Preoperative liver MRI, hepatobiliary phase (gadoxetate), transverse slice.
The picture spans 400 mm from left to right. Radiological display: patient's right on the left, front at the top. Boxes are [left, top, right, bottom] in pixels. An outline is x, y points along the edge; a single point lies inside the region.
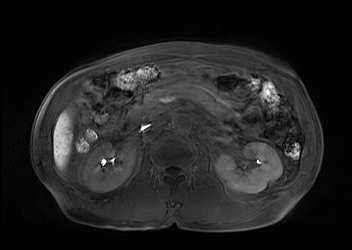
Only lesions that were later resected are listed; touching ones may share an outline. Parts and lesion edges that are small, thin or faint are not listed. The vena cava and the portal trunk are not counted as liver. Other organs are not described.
The liver lies at [54, 110, 72, 170]. Right paraspinal muscle group (erector spinae): (144, 203). The left paraspinal muscle group (erector spinae) lies at [178, 185, 248, 222].